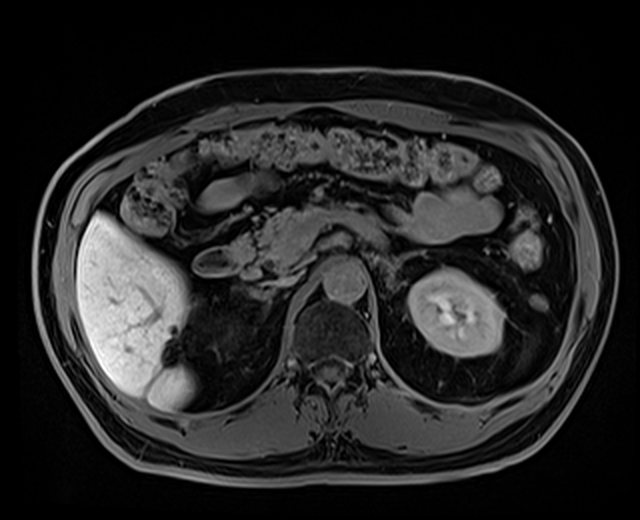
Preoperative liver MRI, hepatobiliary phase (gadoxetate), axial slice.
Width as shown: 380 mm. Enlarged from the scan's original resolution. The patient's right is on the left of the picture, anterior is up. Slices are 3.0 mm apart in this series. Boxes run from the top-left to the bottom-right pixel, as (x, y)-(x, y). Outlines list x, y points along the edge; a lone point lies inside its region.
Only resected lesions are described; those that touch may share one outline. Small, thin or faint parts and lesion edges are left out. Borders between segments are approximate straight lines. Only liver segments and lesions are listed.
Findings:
- S5: outline (94, 216) (103, 216) (113, 222) (132, 242) (165, 260) (179, 274) (185, 302) (183, 319) (93, 347) (90, 345) (78, 307) (76, 270) (80, 244)
- S6: outline (180, 320) (177, 333) (163, 346) (161, 369) (183, 370) (191, 382) (191, 393) (179, 405) (169, 409) (156, 407) (145, 393) (132, 395) (120, 389) (102, 369) (92, 349)
This slice passes through no resected lesion.